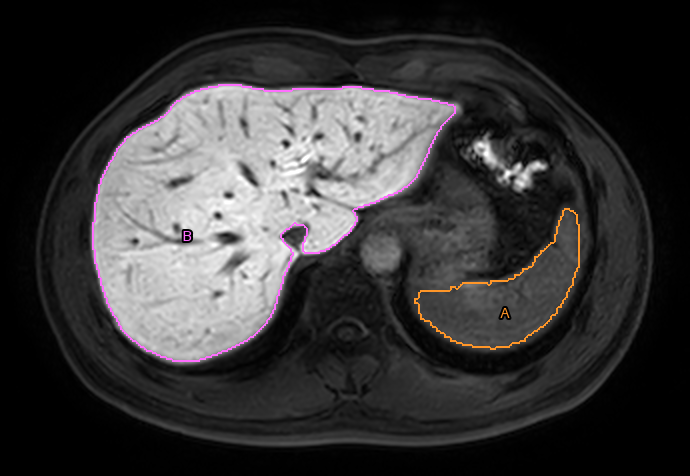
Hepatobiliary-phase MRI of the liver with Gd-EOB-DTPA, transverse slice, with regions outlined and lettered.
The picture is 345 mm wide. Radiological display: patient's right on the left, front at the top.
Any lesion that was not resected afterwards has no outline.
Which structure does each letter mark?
A: spleen
B: liver